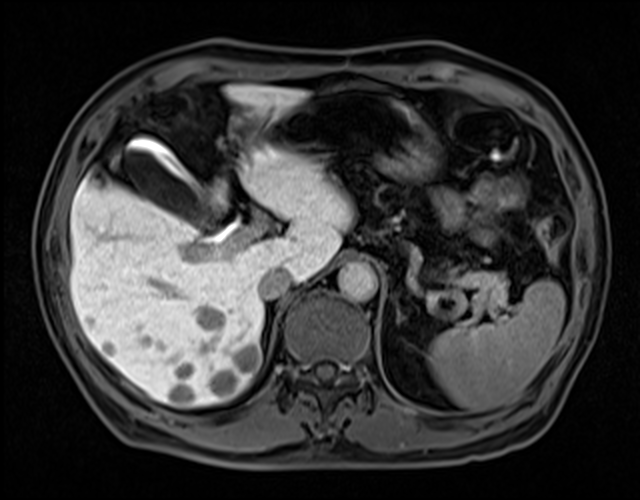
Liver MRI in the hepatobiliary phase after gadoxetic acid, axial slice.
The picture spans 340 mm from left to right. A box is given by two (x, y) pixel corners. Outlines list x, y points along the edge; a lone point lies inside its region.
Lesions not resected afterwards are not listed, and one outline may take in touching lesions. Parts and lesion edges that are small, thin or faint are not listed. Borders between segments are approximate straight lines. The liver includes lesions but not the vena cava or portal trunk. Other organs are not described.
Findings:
- Liver: outline (256, 142) (313, 160) (357, 204) (359, 217) (341, 234) (327, 263) (301, 285) (292, 283) (289, 269) (268, 269) (259, 280) (263, 359) (243, 393) (207, 409) (166, 405) (96, 349) (74, 311) (74, 192) (94, 166) (101, 166) (208, 244) (249, 252) (254, 244) (283, 238) (290, 225) (262, 209) (234, 175) and outline (216, 176) (219, 176) (227, 184) (227, 203) (229, 204) (229, 207) (225, 211) (216, 211) (210, 205) (212, 180) and outline (230, 82) (299, 88) (317, 93) (299, 111) (276, 121) (269, 129) (260, 129) (238, 113) (220, 91) (220, 86)
- Spleen: outline (536, 282) (555, 284) (561, 296) (559, 323) (537, 371) (517, 391) (489, 405) (466, 407) (456, 403) (432, 373) (432, 346) (450, 332) (467, 332) (485, 328) (486, 324) (505, 322) (520, 309)
- Focal liver lesion 1: outline (106, 340) (108, 342) (111, 342) (117, 348) (117, 351) (115, 352) (115, 355) (113, 357) (108, 357) (102, 351) (102, 348) (100, 347); lying in S6; 10 mm across on this slice
- Focal liver lesion 2: outline (142, 334) (149, 334) (156, 340) (161, 338) (163, 343) (169, 346) (169, 351) (167, 353) (162, 353) (160, 348) (155, 345) (152, 345) (149, 349) (144, 349) (138, 341) (138, 338); in S6; 18 mm across on this slice
- Focal liver lesion 3: outline (182, 360) (186, 362) (191, 360) (195, 368) (191, 374) (191, 379) (185, 382) (188, 386) (195, 388) (195, 401) (187, 405) (174, 405) (168, 399) (168, 388) (174, 384) (182, 383) (174, 373) (176, 366); in S6; longest diameter 25 mm here; darker than the surrounding parenchyma
- Focal liver lesion 4: outline (206, 304) (217, 306) (223, 310) (223, 315) (227, 318) (225, 327) (219, 333) (204, 331) (194, 323) (194, 310) (198, 306) (205, 306); lying in S6; 19 mm across on this slice; hypointense relative to the liver
- Focal liver lesion 5: outline (220, 368) (223, 368) (224, 370) (229, 368) (234, 374) (239, 376) (241, 387) (235, 392) (233, 397) (220, 399) (208, 389) (208, 380) (212, 376) (215, 376) (216, 372); in S6; 18 mm across on this slice; hypointense to the surrounding liver
- Focal liver lesion 6: outline (254, 342) (261, 350) (261, 365) (255, 373) (248, 375) (242, 373) (234, 365) (232, 352) (241, 350) (246, 344) (253, 344); located in S6; longest diameter 18 mm here; hypointense relative to the liver